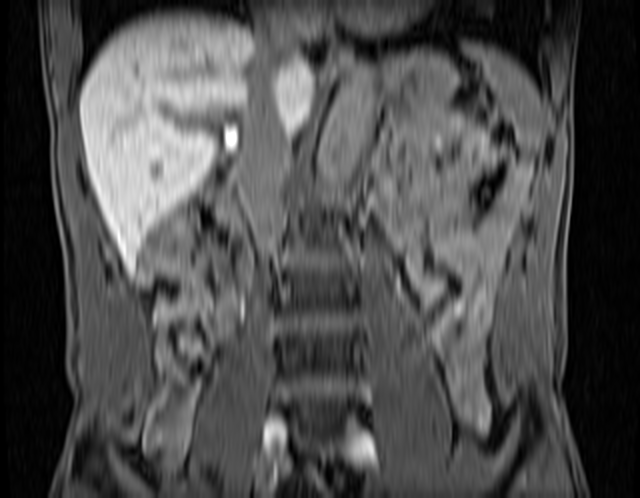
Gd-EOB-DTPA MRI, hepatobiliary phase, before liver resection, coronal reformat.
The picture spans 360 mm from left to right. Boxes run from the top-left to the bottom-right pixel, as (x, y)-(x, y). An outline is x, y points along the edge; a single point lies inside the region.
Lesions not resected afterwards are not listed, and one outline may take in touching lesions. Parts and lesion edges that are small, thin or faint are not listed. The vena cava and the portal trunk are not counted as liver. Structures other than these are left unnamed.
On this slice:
- Liver: outline (149, 12) (210, 12) (213, 19) (226, 19) (245, 37) (253, 38) (255, 60) (245, 82) (247, 116) (213, 126) (219, 154) (209, 169) (207, 185) (181, 198) (160, 223) (149, 225) (137, 250) (137, 272) (127, 273) (118, 244) (110, 241) (86, 172) (76, 101) (90, 63) (104, 48) (106, 38) (126, 31) (137, 19) (146, 19) and outline (291, 56) (307, 57) (315, 88) (313, 116) (305, 119) (298, 136) (286, 135) (272, 104) (274, 82)
- Spleen: outline (467, 44) (482, 44) (485, 50) (490, 44) (493, 50) (510, 56) (537, 88) (543, 122) (528, 167) (518, 166) (520, 144) (516, 141) (514, 119) (504, 101) (498, 98) (496, 82) (490, 79) (482, 63) (468, 54)
No lesion that was later resected is cut by this slice.